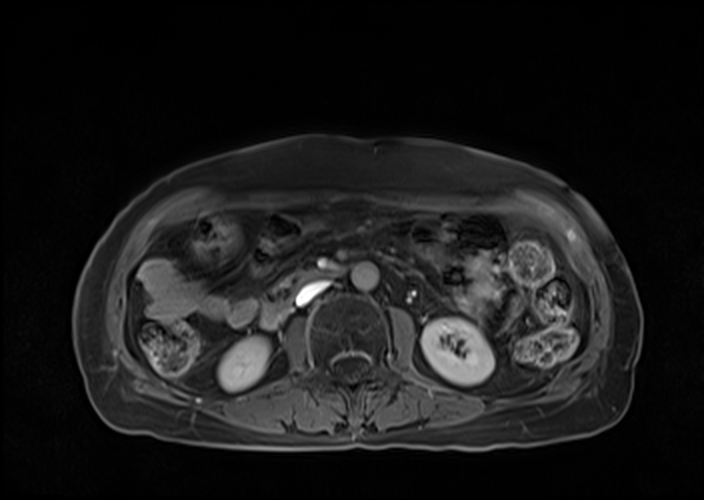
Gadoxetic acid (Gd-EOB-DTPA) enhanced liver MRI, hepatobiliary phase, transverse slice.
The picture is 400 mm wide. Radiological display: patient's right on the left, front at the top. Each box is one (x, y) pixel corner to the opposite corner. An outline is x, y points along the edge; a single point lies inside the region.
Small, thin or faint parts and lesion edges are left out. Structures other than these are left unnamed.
Right paraspinal musculature: (226, 392) to (345, 431). The left paraspinal musculature lies at (366, 386) to (481, 429).